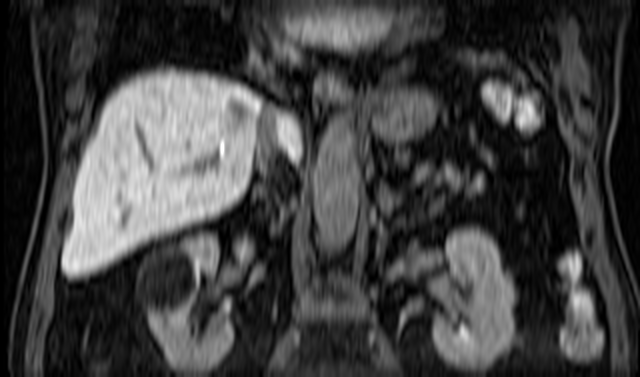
Hepatobiliary-phase MRI of the liver with Gd-EOB-DTPA, coronal reformatted image.
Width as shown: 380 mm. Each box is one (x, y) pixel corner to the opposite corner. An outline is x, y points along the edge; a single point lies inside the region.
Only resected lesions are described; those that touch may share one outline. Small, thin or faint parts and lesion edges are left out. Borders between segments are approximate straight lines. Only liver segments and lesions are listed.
{"S1": "outline 279,112 301,113 301,116 295,119 295,122 299,125 301,139 303,142 303,151 301,154 300,164 290,163 288,154 284,151 284,148 280,145 280,142 276,139", "S5": "outline 83,153 252,153 253,169 232,211 219,211 174,235 159,235 106,270 69,282 60,260 74,228 74,189", "S7": "outline 149,71 176,71 179,77 220,77 223,82 236,82 239,88 250,88 257,104 264,106 265,110 255,111 244,99 231,99 218,81 143,81 142,77 146,77", "S8": "outline 129,77 141,77 143,82 218,82 231,100 244,100 247,106 259,112 259,134 255,136 254,153 84,152 90,136 96,134 98,119 102,116 100,107 106,104 106,95 112,94"}
No resected lesion lies on this slice.